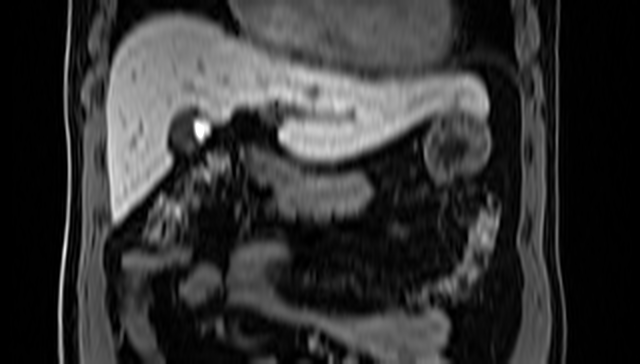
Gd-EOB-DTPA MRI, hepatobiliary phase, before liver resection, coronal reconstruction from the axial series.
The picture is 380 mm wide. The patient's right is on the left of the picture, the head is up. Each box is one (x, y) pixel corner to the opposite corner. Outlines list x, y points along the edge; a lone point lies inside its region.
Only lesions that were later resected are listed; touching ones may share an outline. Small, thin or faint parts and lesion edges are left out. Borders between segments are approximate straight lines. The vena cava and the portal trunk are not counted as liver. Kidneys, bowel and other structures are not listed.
{"liver": "outline 151,15 202,15 237,46 287,66 342,66 365,81 452,76 452,66 479,77 487,109 463,115 441,105 378,151 305,161 278,140 290,119 284,105 237,110 230,120 187,105 167,127 177,160 114,226 102,109 110,56"}
No resected lesion lies on this slice.